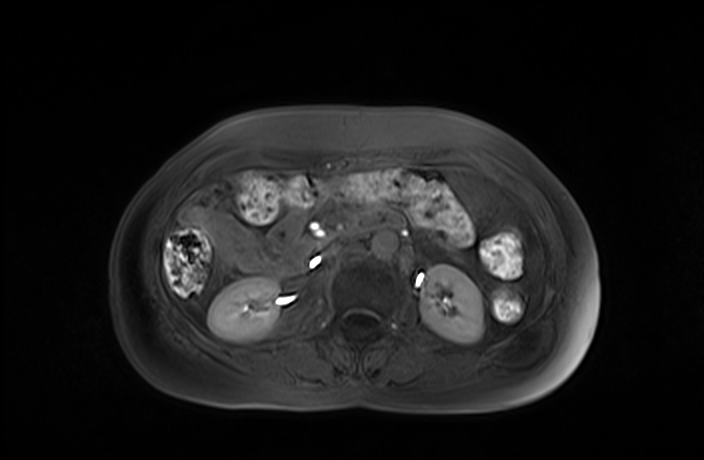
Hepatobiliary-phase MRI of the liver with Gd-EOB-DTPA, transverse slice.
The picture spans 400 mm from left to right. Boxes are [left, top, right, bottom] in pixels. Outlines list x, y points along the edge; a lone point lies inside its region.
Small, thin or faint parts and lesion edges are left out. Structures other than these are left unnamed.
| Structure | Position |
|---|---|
| right paraspinal musculature | (301, 359) |
| left paraspinal musculature | (406, 358) |